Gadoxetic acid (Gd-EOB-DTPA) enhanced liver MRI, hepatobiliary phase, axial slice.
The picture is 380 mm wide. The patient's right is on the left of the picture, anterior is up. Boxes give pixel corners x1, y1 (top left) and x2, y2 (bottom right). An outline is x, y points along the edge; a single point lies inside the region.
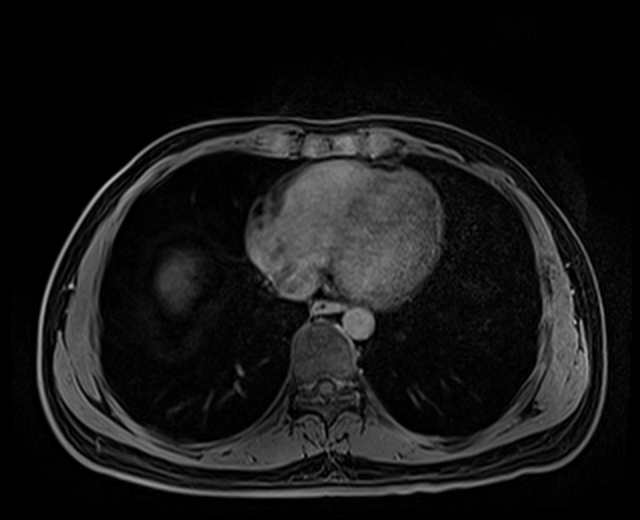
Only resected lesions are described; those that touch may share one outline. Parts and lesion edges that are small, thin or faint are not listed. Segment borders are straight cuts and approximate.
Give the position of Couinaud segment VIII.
(174, 282).
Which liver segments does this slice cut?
Couinaud segment VIII.
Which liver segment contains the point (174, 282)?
Couinaud segment VIII.